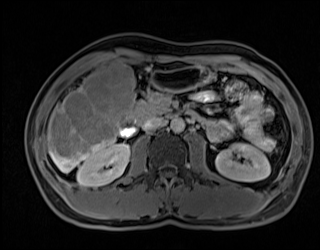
Liver MRI in the hepatobiliary phase after gadoxetic acid, axial slice.
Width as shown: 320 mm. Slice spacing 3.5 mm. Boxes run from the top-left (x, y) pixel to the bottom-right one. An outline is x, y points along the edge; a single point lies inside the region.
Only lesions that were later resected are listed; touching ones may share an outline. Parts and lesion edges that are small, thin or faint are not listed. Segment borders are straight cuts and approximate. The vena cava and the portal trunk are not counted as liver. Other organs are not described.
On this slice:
- Liver: outline 111,61 120,61 133,68 133,76 136,79 133,88 135,101 116,125 115,131 117,135 113,143 99,149 69,171 64,172 53,161 47,145 47,135 52,113 71,93 80,87 84,80 96,72 104,64
- Right paraspinal musculature: outline 144,183 146,194 156,189 161,190 161,207 158,208 154,217 149,214 131,217 105,216 89,211 74,201 76,193 80,191 128,192
- Left paraspinal musculature: outline 196,185 209,188 248,189 262,194 265,197 265,203 243,214 208,218 198,218 198,215 187,212 181,215 178,212 180,206 174,205 173,191 184,186 188,188 187,191 190,194
- Hepatic lesion: outline 111,61 133,68 135,101 116,125 114,139 95,144 90,154 85,153 71,163 48,148 50,122 64,101 82,89 89,76; in S5, partly also S6; longest diameter 117 mm here; hypointense relative to the liver